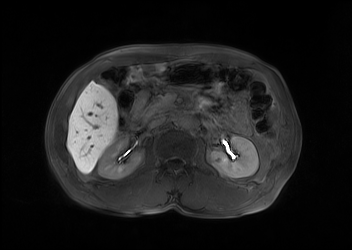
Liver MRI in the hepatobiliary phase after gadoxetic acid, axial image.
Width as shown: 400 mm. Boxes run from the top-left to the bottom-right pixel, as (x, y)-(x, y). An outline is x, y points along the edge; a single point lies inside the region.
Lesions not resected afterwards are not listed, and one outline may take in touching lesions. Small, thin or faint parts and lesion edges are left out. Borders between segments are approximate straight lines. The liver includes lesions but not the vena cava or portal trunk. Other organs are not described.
The liver occupies (67, 81)-(117, 172). Right paraspinal muscle group (erector spinae): (97, 175)-(170, 205). The left paraspinal muscle group (erector spinae) lies at (176, 175)-(246, 209).
No resected lesion lies on this slice.